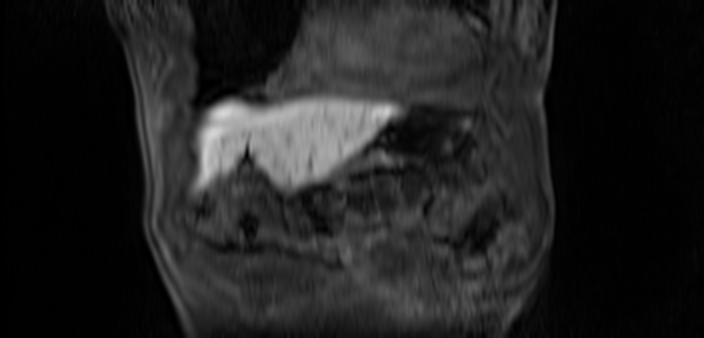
Hepatobiliary-phase MRI of the liver with Gd-EOB-DTPA, coronal reformatted image.
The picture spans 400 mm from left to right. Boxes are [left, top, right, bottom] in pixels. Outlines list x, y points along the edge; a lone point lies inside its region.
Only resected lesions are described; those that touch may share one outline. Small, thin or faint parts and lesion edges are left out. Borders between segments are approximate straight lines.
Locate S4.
Outline 221,100 238,100 241,106 278,106 281,100 302,100 303,104 274,136 265,136 262,142 250,142 249,147 246,142 226,173 215,173 212,179 197,179 200,165 196,157 196,133.
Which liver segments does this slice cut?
S2, S3 and S4.
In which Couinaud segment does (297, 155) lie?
S3.
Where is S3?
Outline 285,126 379,127 379,130 370,142 362,142 349,154 346,163 334,173 327,173 324,179 312,179 310,184 273,184 268,170 256,167 250,143 262,143 265,137 274,137.